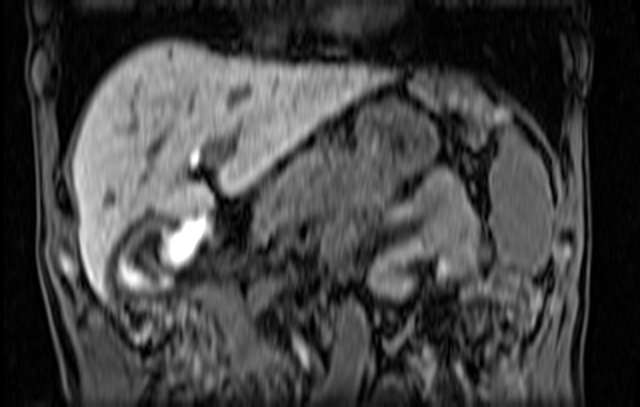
Gd-EOB-DTPA MRI, hepatobiliary phase, before liver resection, coronal reconstruction from the axial series.
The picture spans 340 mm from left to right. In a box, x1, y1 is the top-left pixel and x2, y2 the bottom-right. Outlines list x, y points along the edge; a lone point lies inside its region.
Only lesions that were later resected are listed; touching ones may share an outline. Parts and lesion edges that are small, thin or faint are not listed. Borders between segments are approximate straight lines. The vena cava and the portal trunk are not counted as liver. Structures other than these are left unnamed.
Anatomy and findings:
- Liver: outline 157,40 184,40 202,45 211,57 270,62 273,68 384,68 397,77 355,95 334,118 321,118 238,197 214,196 220,163 187,163 183,179 203,187 209,202 194,214 149,208 131,219 107,255 103,281 111,284 111,298 99,299 82,258 72,154 102,80 124,57
- Spleen: x1=490 y1=141 x2=551 y2=265
This slice passes through no resected lesion.